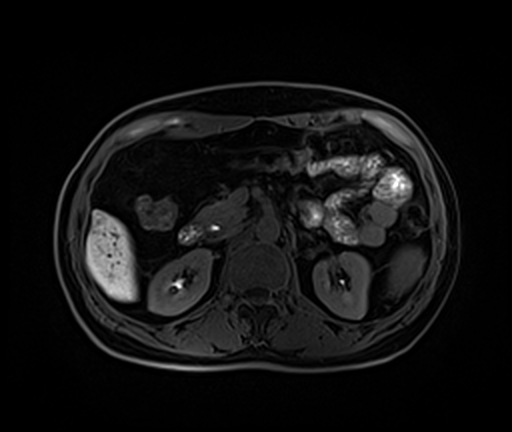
Gd-EOB-DTPA MRI, hepatobiliary phase, before liver resection, axial image.
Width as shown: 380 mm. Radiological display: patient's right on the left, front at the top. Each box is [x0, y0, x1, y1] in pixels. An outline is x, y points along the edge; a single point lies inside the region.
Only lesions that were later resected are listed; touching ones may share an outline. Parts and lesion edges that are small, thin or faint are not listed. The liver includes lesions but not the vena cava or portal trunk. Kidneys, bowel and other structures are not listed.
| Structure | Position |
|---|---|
| liver | [88, 210, 135, 299] |
| spleen | [392, 248, 421, 289] |
| right paraspinal muscle group (erector spinae) | [158, 310, 251, 351] |
| left paraspinal muscle group (erector spinae) | [268, 312, 361, 351] |
No resected lesion lies on this slice.